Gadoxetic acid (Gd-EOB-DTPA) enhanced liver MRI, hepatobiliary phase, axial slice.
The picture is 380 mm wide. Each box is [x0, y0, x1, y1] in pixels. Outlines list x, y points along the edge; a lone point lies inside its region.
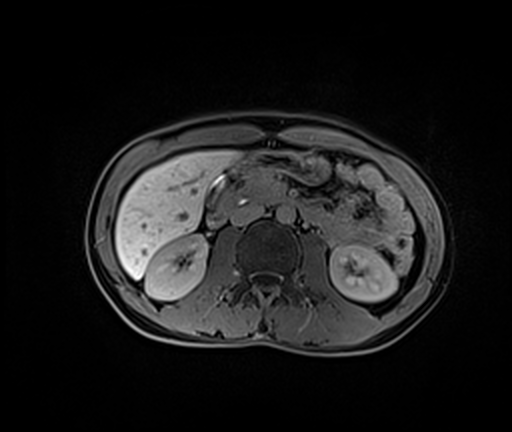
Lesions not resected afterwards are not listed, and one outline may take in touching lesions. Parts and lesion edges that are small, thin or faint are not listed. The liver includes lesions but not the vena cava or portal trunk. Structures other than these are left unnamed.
{"liver": "outline 206,152 231,152 233,157 211,178 203,196 197,225 191,231 186,231 158,247 149,258 143,275 139,279 132,277 122,265 116,247 116,226 120,206 128,190 144,172 156,166 186,154", "right back muscle group (paraspinal)": "[164, 298, 259, 339]", "left back muscle group (paraspinal)": "[274, 304, 375, 345]"}
This slice passes through no resected lesion.